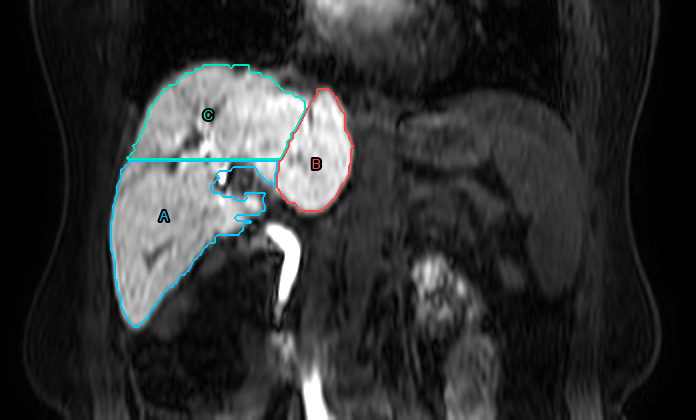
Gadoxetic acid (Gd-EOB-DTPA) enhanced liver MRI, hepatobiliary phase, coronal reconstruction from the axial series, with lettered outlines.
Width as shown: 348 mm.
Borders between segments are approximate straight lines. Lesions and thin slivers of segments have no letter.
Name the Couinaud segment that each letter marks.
A: segment V
B: segment I
C: segment VIII